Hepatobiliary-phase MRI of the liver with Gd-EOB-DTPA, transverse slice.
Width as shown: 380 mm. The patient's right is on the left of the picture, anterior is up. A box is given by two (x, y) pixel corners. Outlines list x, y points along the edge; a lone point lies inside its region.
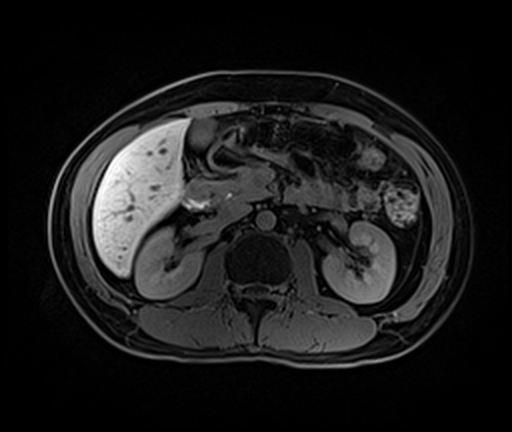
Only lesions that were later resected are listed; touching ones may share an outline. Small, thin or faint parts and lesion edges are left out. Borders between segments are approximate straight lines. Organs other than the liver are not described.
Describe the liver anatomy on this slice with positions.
Segment 5: outline (176, 120) (187, 120) (189, 123) (183, 134) (179, 158) (181, 191) (173, 205) (167, 211) (98, 205) (96, 196) (100, 184) (116, 154) (148, 130). Segment 6 is seen at outline (94, 204) (165, 212) (139, 238) (127, 275) (118, 275) (112, 271) (98, 253) (94, 241).